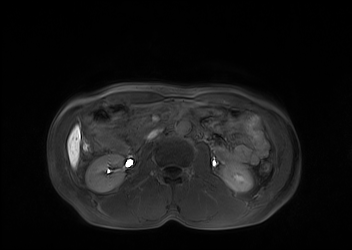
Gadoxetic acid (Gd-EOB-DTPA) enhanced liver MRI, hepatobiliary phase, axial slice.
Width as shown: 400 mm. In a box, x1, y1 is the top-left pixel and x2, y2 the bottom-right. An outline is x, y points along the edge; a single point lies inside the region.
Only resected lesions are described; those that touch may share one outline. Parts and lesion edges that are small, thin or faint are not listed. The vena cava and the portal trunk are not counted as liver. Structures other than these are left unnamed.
The liver occupies x1=68 y1=125 x2=79 y2=165. Right paraspinal muscle group (erector spinae): (147, 201). Left paraspinal muscle group (erector spinae): x1=177 y1=181 x2=243 y2=220.
This slice passes through no resected lesion.